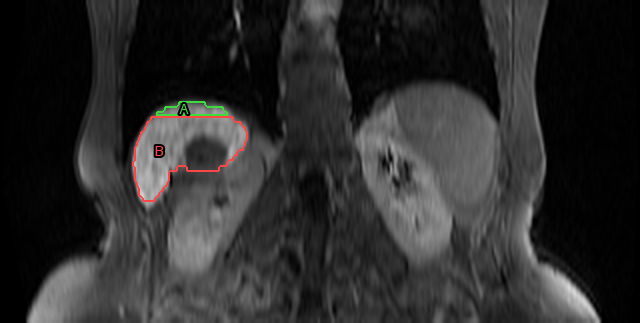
Preoperative liver MRI, hepatobiliary phase (gadoxetate), coronal reformatted image, with regions outlined and lettered.
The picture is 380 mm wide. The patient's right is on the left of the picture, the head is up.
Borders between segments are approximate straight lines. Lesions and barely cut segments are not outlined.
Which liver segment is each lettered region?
A: segment VII (right posterior section, superior)
B: segment VI (right posterior section, inferior)